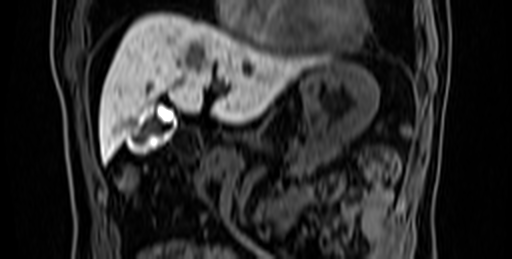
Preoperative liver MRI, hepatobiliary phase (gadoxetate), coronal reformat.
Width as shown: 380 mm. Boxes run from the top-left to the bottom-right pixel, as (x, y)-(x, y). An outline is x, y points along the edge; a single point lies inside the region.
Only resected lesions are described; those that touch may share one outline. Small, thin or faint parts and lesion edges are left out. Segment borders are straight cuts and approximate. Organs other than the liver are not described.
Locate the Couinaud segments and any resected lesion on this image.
Segment 2 lies at outline (232, 40) (236, 40) (239, 45) (247, 45) (249, 49) (259, 49) (261, 53) (273, 53) (275, 57) (323, 59) (320, 64) (310, 64) (308, 68) (302, 68) (282, 88) (230, 88) (226, 80) (226, 69) (230, 67). Segment 3 occupies outline (230, 89) (279, 89) (279, 91) (257, 116) (251, 116) (249, 120) (222, 120) (212, 110) (217, 101) (228, 95). Segment 4 occupies outline (191, 20) (196, 24) (210, 24) (218, 32) (224, 32) (226, 36) (231, 37) (229, 67) (225, 69) (225, 80) (211, 80) (203, 86) (201, 104) (197, 112) (186, 112) (176, 104) (192, 63). Segment 5 occupies outline (105, 81) (185, 83) (181, 86) (176, 100) (173, 100) (168, 92) (163, 92) (155, 104) (145, 108) (135, 118) (129, 136) (124, 137) (111, 156) (103, 161) (100, 152) (100, 102). Segment 8 is seen at outline (151, 12) (174, 12) (176, 16) (187, 17) (191, 37) (191, 63) (185, 80) (106, 80) (110, 65) (128, 29) (141, 16) (149, 16). The focal liver lesion is seen at outline (203, 32) (211, 33) (211, 39) (205, 41) (205, 51) (209, 61) (205, 71) (181, 72) (174, 59) (174, 53) (184, 53) (188, 41) (197, 40), lying in segment 4, extending into segment 8, measuring 37 mm on this slice, hypointense relative to the liver.